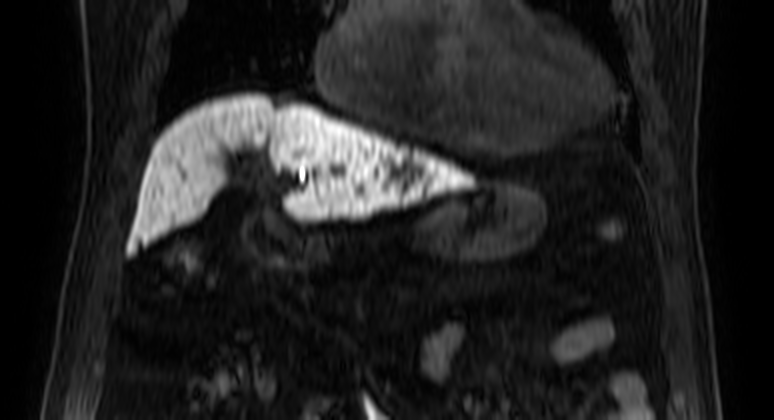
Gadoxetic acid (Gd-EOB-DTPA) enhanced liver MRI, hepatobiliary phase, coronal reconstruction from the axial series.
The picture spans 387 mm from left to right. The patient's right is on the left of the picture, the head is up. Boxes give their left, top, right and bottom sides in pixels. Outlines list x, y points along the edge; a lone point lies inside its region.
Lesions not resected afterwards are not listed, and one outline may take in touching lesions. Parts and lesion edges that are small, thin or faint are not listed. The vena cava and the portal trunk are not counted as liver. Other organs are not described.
The liver occupies outline (239, 88) (306, 100) (353, 124) (406, 136) (468, 172) (473, 182) (433, 191) (416, 203) (385, 203) (356, 219) (297, 219) (288, 214) (284, 197) (298, 192) (310, 171) (233, 171) (202, 219) (181, 223) (182, 231) (155, 239) (130, 258) (146, 169) (164, 133) (189, 108). Focal liver lesion: left=376, top=148, right=445, bottom=191, 37 mm across on this slice.